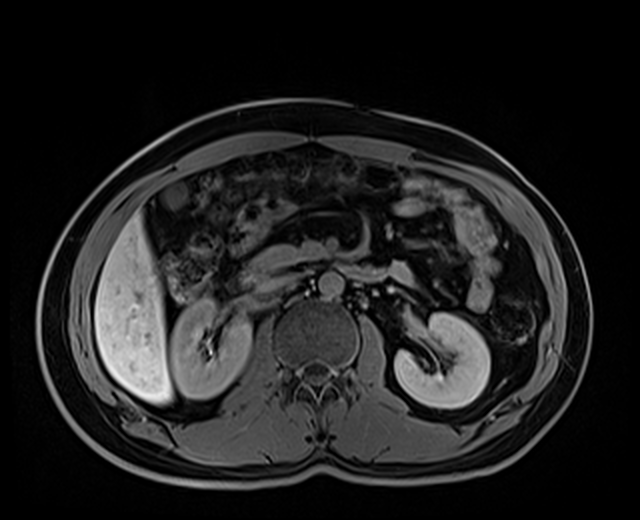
Hepatobiliary-phase MRI of the liver with Gd-EOB-DTPA, axial slice.
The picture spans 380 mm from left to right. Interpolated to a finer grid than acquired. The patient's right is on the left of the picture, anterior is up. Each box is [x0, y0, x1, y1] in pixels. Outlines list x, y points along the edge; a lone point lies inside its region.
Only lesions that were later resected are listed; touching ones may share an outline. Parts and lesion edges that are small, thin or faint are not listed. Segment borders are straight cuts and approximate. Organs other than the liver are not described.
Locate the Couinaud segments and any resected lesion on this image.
S5 lies at outline 136,214 141,218 141,231 149,252 161,315 96,323 96,294 104,264 120,232. S6 occupies outline 156,316 161,316 163,324 165,367 171,386 171,395 165,401 144,399 122,385 106,367 96,337 96,324.